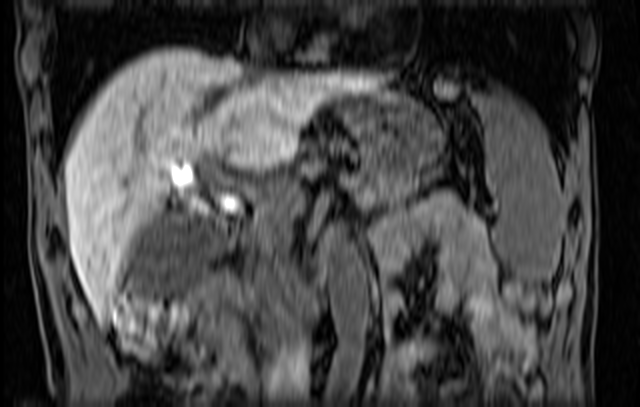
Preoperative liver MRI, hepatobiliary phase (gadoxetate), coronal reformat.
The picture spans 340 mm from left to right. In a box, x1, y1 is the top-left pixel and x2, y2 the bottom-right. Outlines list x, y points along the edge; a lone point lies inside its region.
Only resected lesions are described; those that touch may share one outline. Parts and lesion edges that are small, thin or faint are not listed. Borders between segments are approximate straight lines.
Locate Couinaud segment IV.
Outline 217,62 234,62 239,69 239,83 247,85 247,112 233,120 221,142 221,151 227,154 229,163 202,163 202,159 208,156 208,131 218,94.
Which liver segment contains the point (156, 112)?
Couinaud segment VIII.
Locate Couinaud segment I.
Outline 243,113 270,113 297,136 297,151 286,163 275,163 272,169 239,169 236,163 230,163 228,154 222,151 222,142 230,125.
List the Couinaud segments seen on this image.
Couinaud segments I, II, IV, V and VIII.
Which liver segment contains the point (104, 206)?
Couinaud segment V.